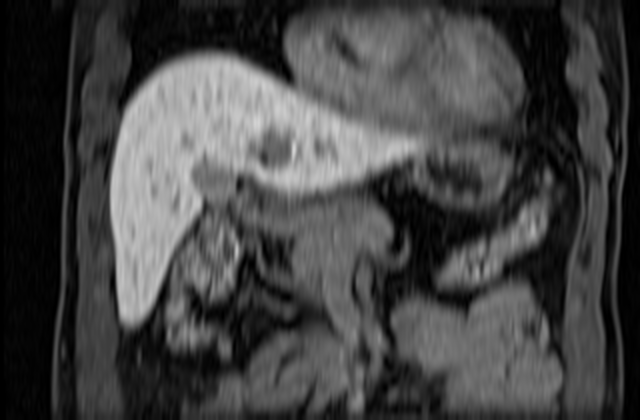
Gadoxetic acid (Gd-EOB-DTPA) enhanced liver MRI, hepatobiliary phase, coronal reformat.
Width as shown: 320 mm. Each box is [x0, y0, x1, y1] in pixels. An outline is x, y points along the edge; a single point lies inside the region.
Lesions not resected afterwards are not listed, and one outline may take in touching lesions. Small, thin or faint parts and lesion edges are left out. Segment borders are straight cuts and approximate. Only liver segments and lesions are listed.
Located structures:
- Segment II: outline 312,105 328,105 331,112 340,112 343,119 364,119 367,126 390,126 393,133 424,133 423,152 291,154 290,148 308,131
- Segment III: outline 293,154 410,154 411,159 393,160 390,167 375,167 366,181 349,181 346,188 337,188 334,195 315,195 312,188 267,188 264,181 256,180 256,175 270,175 276,161 290,161
- Segment IV: outline 203,56 240,56 273,91 311,99 307,131 289,148 291,159 259,162 270,174 221,167 204,152 198,127 190,124
- Segment V: outline 114,147 203,147 207,155 191,169 193,187 201,190 201,215 183,232 179,250 169,260 161,299 140,328 121,328 116,320 110,229
- Segment VIII: outline 181,56 201,57 201,82 189,99 189,124 197,127 203,146 113,146 124,106 130,103 134,92 141,84 148,84 157,70 178,63
This slice passes through no resected lesion.